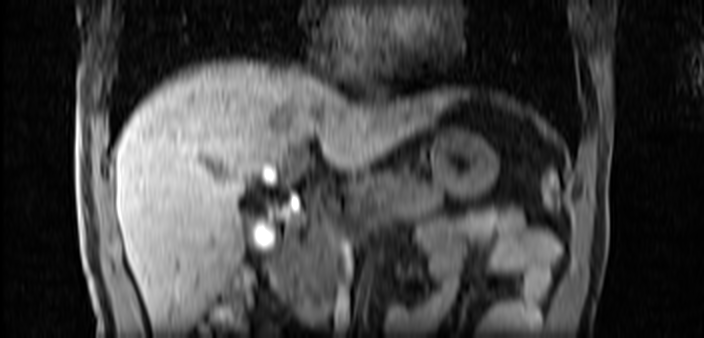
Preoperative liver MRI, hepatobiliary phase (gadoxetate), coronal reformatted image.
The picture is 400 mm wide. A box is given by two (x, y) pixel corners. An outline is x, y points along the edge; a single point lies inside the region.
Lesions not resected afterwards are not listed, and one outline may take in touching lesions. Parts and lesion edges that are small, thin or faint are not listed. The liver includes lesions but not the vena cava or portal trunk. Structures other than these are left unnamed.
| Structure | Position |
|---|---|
| liver | outline (211, 58) (268, 58) (267, 69) (298, 69) (349, 106) (394, 106) (421, 95) (453, 98) (426, 126) (401, 136) (362, 168) (337, 168) (324, 157) (320, 138) (309, 136) (256, 179) (246, 179) (237, 196) (243, 244) (237, 267) (207, 302) (205, 315) (187, 328) (187, 337) (152, 337) (116, 204) (120, 138) (142, 101) (160, 85) |
No lesion that was later resected is cut by this slice.